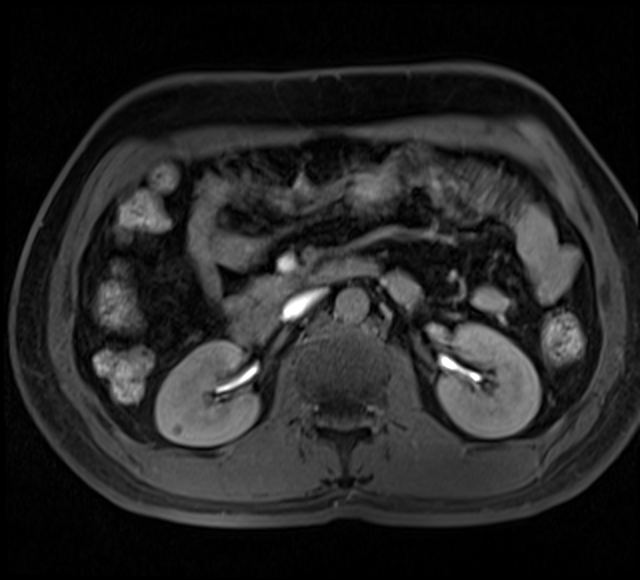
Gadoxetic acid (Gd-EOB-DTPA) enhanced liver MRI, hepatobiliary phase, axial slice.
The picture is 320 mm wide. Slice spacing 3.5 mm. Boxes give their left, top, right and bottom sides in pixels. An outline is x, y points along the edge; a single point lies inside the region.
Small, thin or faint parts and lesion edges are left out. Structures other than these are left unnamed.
Anatomy and findings:
- Right paraspinal musculature: outline (292, 428) (301, 430) (303, 439) (314, 446) (327, 446) (339, 454) (337, 477) (324, 477) (313, 491) (297, 497) (234, 501) (190, 495) (162, 485) (148, 471) (148, 462) (156, 454) (225, 462) (245, 452) (252, 442)
- Left paraspinal musculature: outline (390, 426) (464, 452) (503, 454) (537, 446) (541, 461) (521, 483) (483, 499) (434, 499) (397, 491) (370, 491) (368, 482) (376, 474) (358, 477) (350, 467) (350, 458) (360, 442) (377, 440)